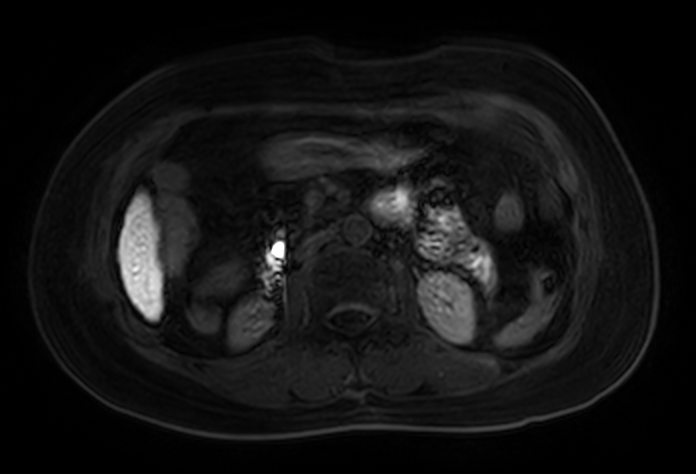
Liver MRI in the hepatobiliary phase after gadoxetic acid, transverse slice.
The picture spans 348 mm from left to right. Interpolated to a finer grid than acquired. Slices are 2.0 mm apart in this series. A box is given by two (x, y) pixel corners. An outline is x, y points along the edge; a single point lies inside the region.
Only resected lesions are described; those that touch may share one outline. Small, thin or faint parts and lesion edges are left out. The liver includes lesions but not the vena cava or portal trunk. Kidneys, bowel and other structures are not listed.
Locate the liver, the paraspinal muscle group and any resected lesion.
Liver: outline (140, 192) (147, 200) (155, 228) (153, 259) (161, 276) (161, 307) (155, 317) (148, 317) (130, 297) (120, 263) (120, 238) (126, 216). The right paraspinal muscle group occupies outline (288, 346) (311, 346) (314, 356) (318, 352) (339, 356) (347, 368) (343, 387) (325, 397) (302, 397) (297, 391) (288, 391) (291, 401) (256, 401) (240, 397) (214, 377) (216, 370) (253, 366). The left paraspinal muscle group is seen at outline (414, 336) (425, 338) (446, 352) (489, 356) (497, 364) (497, 375) (483, 389) (463, 395) (440, 395) (425, 383) (415, 393) (394, 393) (366, 375) (362, 356) (368, 346) (391, 342) (398, 348) (407, 348).
No resected lesion lies on this slice.